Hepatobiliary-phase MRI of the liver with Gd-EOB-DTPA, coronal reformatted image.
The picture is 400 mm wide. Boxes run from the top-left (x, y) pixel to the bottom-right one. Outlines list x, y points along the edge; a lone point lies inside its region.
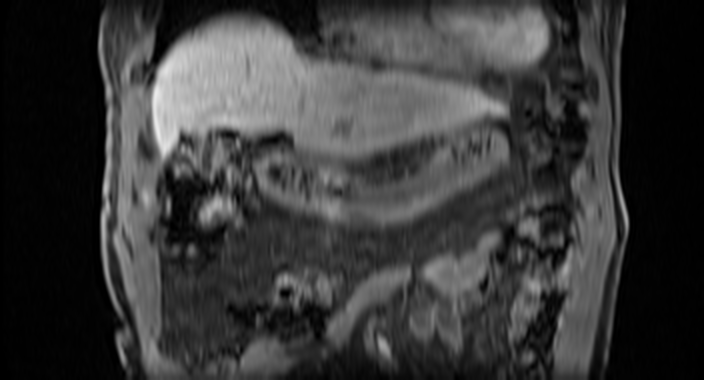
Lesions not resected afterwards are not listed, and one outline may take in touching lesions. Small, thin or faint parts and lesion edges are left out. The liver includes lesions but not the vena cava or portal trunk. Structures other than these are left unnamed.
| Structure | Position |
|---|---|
| liver | (150, 16) to (509, 157) |
No lesion that was later resected is cut by this slice.